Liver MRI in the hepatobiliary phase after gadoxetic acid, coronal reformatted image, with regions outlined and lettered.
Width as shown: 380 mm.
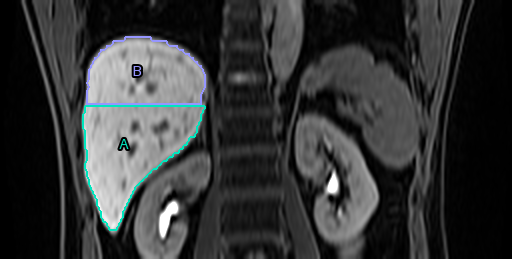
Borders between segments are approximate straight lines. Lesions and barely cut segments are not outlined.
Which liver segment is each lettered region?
A: segment VI
B: segment VII